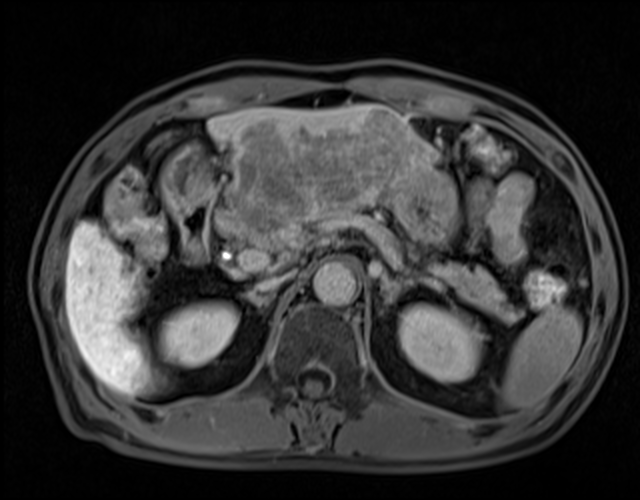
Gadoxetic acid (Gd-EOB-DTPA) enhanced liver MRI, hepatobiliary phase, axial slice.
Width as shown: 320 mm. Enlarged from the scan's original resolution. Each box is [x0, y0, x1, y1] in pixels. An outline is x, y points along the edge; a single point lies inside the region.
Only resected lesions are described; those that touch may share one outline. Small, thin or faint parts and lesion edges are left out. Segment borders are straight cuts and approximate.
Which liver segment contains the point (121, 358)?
Segment VI.
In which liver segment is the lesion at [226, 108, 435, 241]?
Segment III.
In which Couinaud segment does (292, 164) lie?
Segment III.
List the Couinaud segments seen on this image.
Segments III, V and VI.
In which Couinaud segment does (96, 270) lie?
Segment V.
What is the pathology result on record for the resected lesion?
Hepatocellular carcinoma.